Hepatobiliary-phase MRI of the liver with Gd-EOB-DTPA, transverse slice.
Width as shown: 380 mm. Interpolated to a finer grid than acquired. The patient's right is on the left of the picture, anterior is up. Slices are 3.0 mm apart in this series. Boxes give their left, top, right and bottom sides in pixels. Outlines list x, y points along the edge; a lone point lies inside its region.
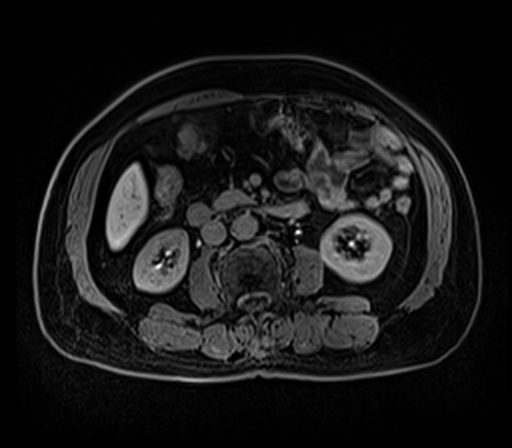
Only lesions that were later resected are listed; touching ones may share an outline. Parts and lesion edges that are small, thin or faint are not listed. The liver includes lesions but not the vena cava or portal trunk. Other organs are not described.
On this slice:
- Liver: left=106, top=164, right=145, bottom=247
- Right paraspinal muscle group (erector spinae): left=138, top=318, right=253, bottom=359
- Left paraspinal muscle group (erector spinae): left=266, top=310, right=377, bottom=353
No resected lesion lies on this slice.